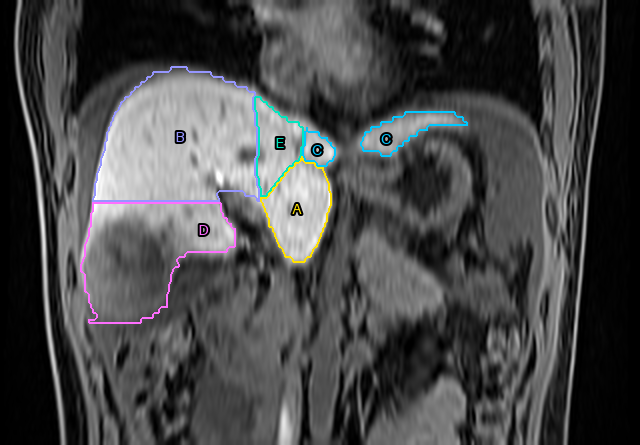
Gadoxetic acid (Gd-EOB-DTPA) enhanced liver MRI, hepatobiliary phase, coronal reconstruction from the axial series, with regions outlined and lettered.
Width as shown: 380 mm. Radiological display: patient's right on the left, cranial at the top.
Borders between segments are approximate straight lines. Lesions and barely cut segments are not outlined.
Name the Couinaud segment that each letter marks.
A: segment I
B: segment VIII
C: segment II
D: segment V
E: segment IV